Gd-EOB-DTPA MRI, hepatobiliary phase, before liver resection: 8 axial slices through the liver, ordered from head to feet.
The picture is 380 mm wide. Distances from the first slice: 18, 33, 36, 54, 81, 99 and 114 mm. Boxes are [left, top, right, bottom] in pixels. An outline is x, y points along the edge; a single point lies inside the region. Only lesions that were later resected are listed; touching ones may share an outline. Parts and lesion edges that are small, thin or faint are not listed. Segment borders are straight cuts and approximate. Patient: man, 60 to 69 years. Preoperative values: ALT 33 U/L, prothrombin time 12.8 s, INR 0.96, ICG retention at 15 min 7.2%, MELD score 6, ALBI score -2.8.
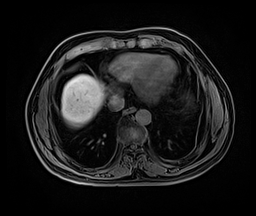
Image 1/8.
Cuts segments IV, VII and VIII.
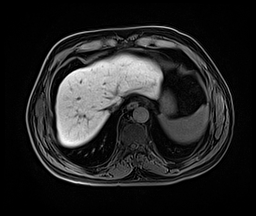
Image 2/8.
Cuts segments II, IV, VII and VIII.
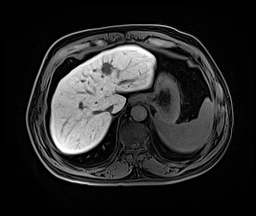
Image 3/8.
Cuts segments I, II, IV, VII and VIII. Hepatic lesion at [101, 63, 113, 75], lying in segment II, 20 mm across on this slice, darker than the surrounding parenchyma.
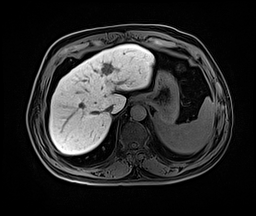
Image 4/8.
Cuts segments I, II, IV, VII and VIII. Hepatic lesion at [101, 63, 113, 75], lying in segment II, measuring 21 mm on this slice, hypointense to the surrounding liver.
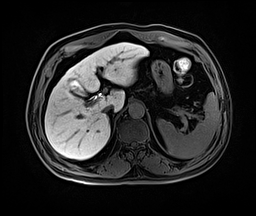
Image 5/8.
Cuts segments I, III, IV, VII and VIII.
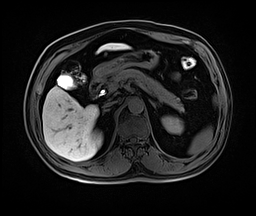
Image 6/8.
Cuts segments III, V and VI.
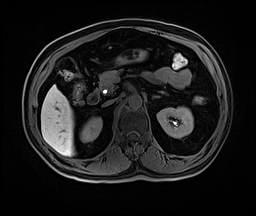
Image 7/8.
Cuts segments V and VI.
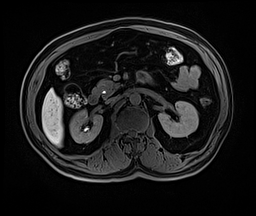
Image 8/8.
Cuts the liver.
Summary: hepatic lesion in segment II, up to 21 mm across; later resected. Pathology result on record: intrahepatic cholangiocarcinoma. Non-tumoral liver on pathology: fibrosis or cirrhosis.
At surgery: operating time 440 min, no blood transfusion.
No post-hepatectomy liver failure of grade B or C was recorded.